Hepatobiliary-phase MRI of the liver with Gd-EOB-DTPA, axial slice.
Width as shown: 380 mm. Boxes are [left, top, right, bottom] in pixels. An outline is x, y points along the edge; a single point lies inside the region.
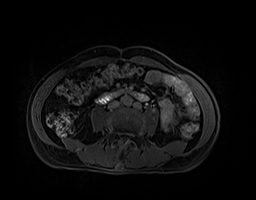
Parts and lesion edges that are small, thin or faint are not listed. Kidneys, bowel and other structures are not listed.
Right paraspinal musculature: outline 95,145 103,145 105,152 107,151 107,145 110,145 117,151 117,160 114,166 106,166 98,163 87,164 79,157 79,152. The left paraspinal musculature lies at outline 148,147 161,148 170,153 172,156 169,160 161,165 127,167 126,159 130,150 131,151 133,149 139,149 139,155 141,156 146,151.